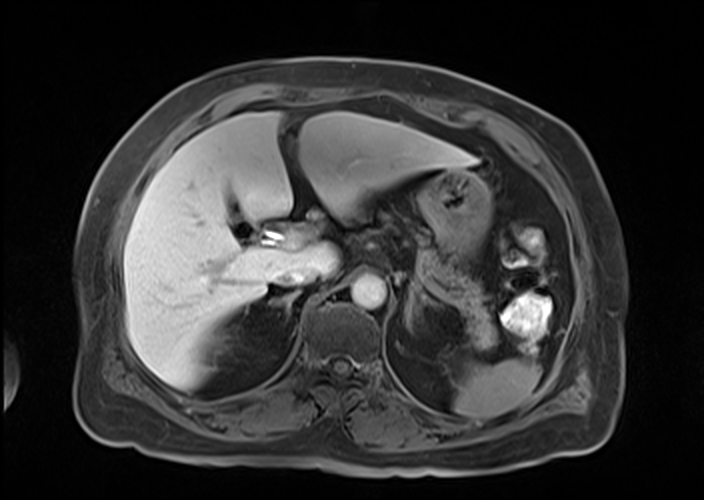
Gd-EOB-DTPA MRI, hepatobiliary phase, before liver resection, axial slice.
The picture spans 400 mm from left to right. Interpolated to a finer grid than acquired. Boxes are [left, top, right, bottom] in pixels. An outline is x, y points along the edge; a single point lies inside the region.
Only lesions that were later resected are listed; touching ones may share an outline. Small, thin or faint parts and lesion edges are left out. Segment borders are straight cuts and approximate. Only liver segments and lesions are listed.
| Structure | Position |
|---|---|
| segment I | outline 320,242 329,242 337,248 337,267 329,277 322,277 315,271 284,271 282,252 299,252 |
| segment III | outline 326,112 353,112 397,122 441,138 479,161 465,167 436,167 412,173 387,187 374,189 349,213 332,215 318,197 300,153 302,124 308,118 |
| segment IV | outline 244,112 283,112 277,128 277,149 293,194 293,207 285,215 262,217 186,145 204,130 |
| segment V | outline 184,146 193,150 263,218 250,219 235,199 229,200 229,231 242,250 281,250 283,275 277,281 124,279 126,238 140,200 156,172 |
| segment VI | outline 124,280 267,280 267,291 257,301 242,305 241,309 226,315 213,326 211,343 199,360 205,366 205,375 195,389 178,389 156,377 130,345 |